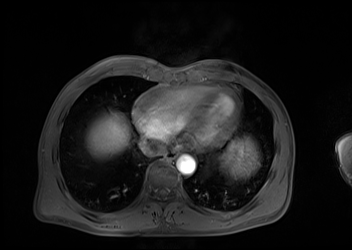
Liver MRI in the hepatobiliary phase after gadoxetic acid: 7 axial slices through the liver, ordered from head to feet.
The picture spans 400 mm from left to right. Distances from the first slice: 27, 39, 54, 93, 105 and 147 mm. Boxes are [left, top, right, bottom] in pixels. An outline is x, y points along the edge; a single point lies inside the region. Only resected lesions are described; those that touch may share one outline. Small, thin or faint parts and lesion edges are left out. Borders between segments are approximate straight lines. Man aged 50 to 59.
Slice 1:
Seen here: segment VIII.
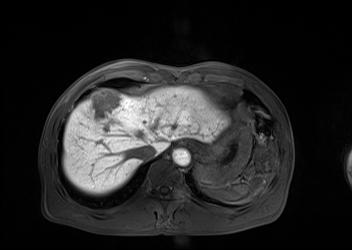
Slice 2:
Seen here: segments I, II, IV, VII and VIII. Focal liver lesion at [90, 90, 121, 121], lying in segments IV and VIII, measuring 40 mm on this slice, hypointense relative to the liver.
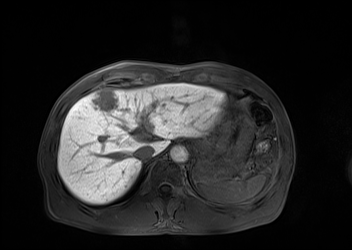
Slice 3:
Seen here: segments I, II, IV, VII and VIII. Focal liver lesion at [92, 90, 118, 111], lying in segment IV, partly also segment VIII, longest diameter 31 mm here, hypointense to the surrounding liver.
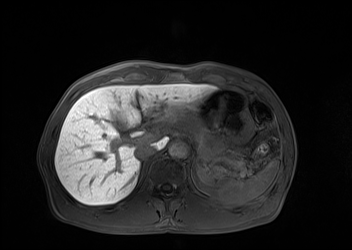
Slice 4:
Seen here: segments I, III, IV, V and VI.
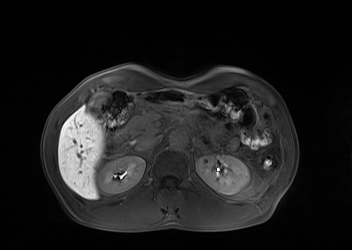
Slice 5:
Seen here: segments V and VI.
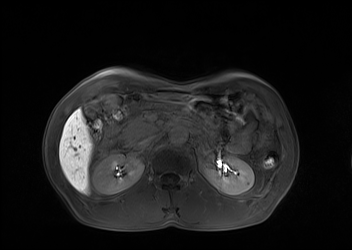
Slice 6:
Seen here: the liver.
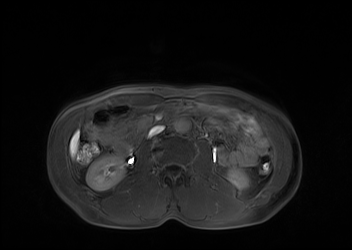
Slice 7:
Seen here: the liver.
Impression: focal liver lesion in segments IV and VIII, up to 41 mm across; later resected. Pathology result on record: hepatocellular carcinoma. Non-tumoral liver on pathology: fibrosis or cirrhosis.